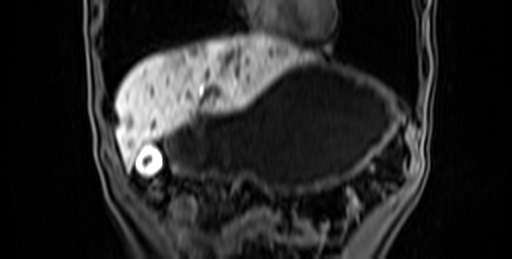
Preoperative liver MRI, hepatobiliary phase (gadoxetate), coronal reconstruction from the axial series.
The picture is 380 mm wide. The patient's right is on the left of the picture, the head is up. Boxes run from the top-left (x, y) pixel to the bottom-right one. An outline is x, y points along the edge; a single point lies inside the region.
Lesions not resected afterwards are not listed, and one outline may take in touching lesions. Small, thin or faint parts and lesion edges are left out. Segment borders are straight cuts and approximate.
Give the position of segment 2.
Outline 205,36 286,36 288,40 296,40 299,45 305,45 323,59 300,60 298,64 284,68 273,78 274,88 222,88 220,84 211,84 204,88.
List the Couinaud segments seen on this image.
Segments 2, 3, 4, 5 and 8.
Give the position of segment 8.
Outline 140,57 149,57 149,83 145,86 147,112 119,113 118,102 112,98 116,95 120,82 140,63.
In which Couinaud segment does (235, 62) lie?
Segment 2.